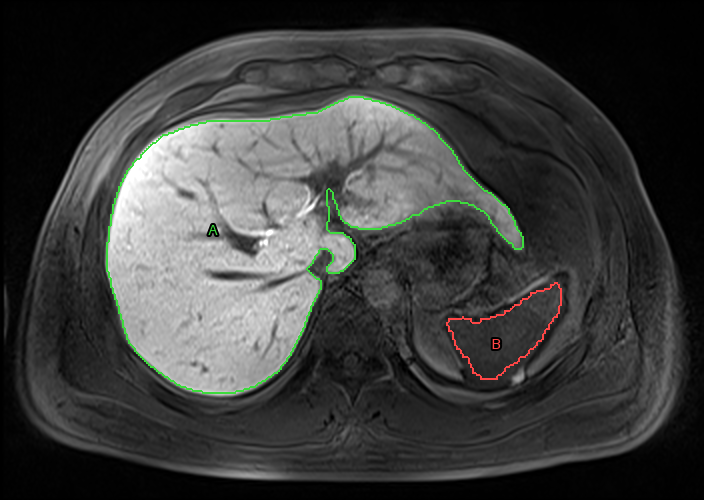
Hepatobiliary-phase MRI of the liver with Gd-EOB-DTPA, axial image, with regions outlined and lettered.
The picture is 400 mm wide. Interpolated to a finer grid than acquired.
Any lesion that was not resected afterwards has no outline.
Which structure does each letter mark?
A: liver
B: spleen